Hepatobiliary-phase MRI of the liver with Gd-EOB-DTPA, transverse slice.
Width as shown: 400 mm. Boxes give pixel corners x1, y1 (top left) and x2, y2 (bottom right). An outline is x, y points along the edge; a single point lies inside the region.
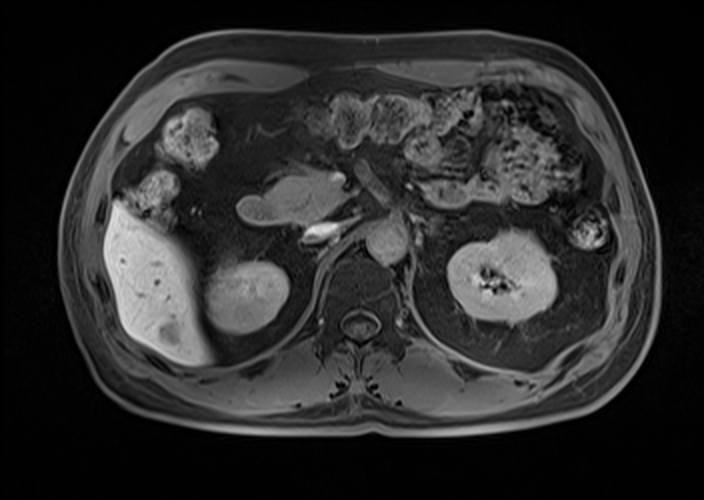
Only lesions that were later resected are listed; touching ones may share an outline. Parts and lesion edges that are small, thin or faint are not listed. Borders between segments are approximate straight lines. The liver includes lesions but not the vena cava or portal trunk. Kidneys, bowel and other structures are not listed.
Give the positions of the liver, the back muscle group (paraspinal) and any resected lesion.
The liver occupies x1=104 y1=200 x2=211 y2=365. Right back muscle group (paraspinal): x1=206 y1=348 x2=351 y2=411. The left back muscle group (paraspinal) lies at x1=364 y1=350 x2=521 y2=411.
No resected lesion lies on this slice.